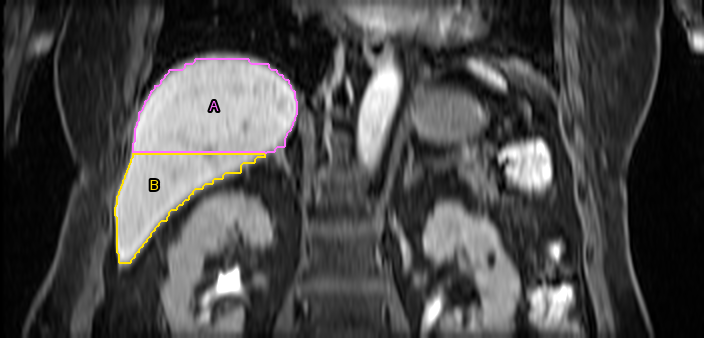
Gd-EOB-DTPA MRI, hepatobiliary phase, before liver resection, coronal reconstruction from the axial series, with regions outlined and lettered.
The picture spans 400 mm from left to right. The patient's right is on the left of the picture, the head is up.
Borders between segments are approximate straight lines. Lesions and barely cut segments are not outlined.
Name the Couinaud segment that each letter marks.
A: segment VII
B: segment VI